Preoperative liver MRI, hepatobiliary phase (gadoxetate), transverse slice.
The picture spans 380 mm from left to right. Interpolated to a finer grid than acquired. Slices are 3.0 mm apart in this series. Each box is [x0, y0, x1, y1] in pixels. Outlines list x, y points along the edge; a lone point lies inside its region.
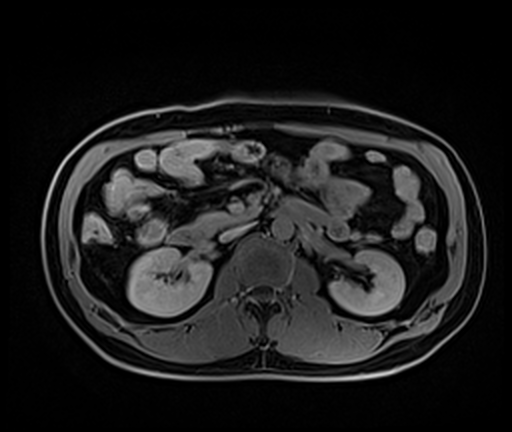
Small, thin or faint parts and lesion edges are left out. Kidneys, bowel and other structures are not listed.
The right back muscle group (paraspinal) lies at outline 230,312 235,314 238,320 257,320 257,337 249,342 251,347 231,357 222,357 217,361 182,361 164,355 140,341 142,334 175,332 190,326 195,328 212,318. Left back muscle group (paraspinal): outline 294,306 329,320 340,332 344,322 377,330 381,343 349,363 302,361 297,355 276,351 278,342 268,339 266,322 279,314 289,324.